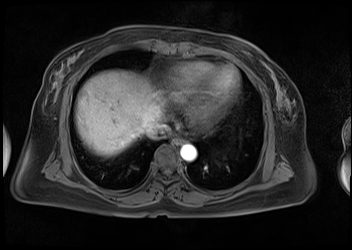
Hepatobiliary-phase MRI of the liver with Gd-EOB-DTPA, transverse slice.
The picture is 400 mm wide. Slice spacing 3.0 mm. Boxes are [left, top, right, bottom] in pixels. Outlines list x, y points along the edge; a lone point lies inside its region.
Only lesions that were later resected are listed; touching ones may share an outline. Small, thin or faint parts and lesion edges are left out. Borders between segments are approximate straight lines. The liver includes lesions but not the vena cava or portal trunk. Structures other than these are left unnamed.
The liver occupies [74, 70, 157, 153].
No resected lesion lies on this slice.